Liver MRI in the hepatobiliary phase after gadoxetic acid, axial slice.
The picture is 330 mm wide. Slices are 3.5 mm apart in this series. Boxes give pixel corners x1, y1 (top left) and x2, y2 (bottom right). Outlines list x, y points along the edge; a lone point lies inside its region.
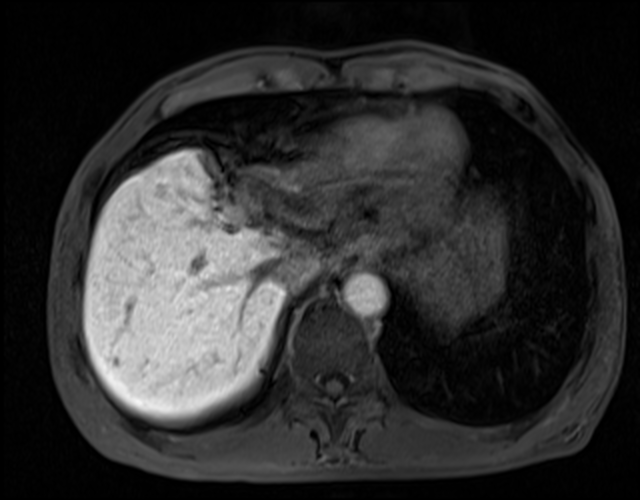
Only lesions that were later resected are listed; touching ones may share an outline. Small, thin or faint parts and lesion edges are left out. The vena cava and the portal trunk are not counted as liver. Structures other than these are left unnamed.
{"liver": "x1=82 y1=146 x2=285 y2=423"}
This slice passes through no resected lesion.